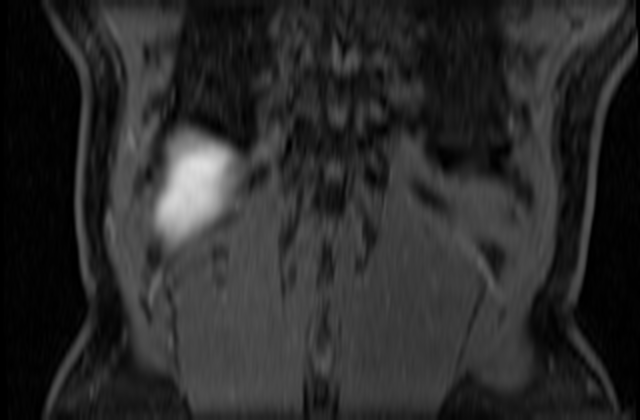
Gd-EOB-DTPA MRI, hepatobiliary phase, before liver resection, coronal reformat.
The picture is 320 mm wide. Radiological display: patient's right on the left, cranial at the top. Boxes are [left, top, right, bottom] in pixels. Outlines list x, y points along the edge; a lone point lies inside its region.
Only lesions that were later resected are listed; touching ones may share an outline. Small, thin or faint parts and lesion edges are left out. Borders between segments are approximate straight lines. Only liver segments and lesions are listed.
Segment 6 lies at outline 172,146 231,147 231,159 239,169 237,194 226,209 217,211 217,222 198,237 185,237 182,244 165,244 156,236 160,225 152,201 160,194 164,148. Segment 7: outline 183,133 196,133 197,138 199,140 232,140 233,145 232,146 173,146 172,141 180,140 182,138.